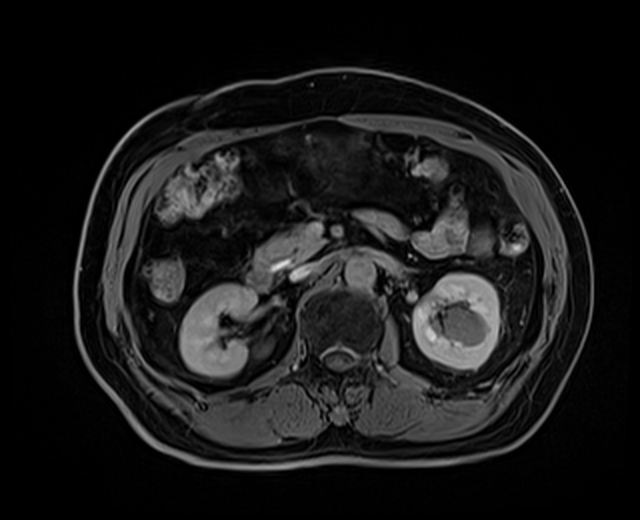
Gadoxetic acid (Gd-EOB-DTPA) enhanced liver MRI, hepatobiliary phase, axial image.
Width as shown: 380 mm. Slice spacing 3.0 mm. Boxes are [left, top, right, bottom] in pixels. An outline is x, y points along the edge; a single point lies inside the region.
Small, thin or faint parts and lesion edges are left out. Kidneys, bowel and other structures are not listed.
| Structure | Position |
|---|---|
| right back muscle group (paraspinal) | [198, 386, 337, 445] |
| left back muscle group (paraspinal) | [346, 382, 485, 439] |